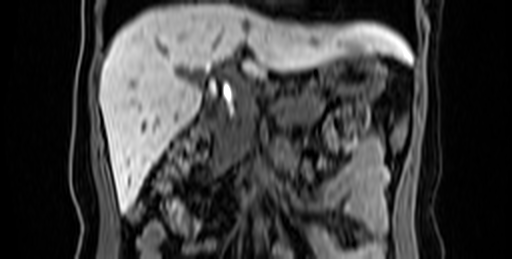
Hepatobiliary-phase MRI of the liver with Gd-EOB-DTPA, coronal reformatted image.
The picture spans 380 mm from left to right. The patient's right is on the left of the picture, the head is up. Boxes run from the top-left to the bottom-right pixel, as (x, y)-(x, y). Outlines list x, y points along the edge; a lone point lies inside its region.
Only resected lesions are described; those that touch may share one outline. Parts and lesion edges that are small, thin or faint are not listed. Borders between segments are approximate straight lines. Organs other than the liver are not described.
Segment I lies at (251, 66). Segment II lies at (255, 32). Segment III lies at (283, 59). Segment IV: (226, 32). Segment V is seen at (142, 111). Segment VIII lies at (171, 38).